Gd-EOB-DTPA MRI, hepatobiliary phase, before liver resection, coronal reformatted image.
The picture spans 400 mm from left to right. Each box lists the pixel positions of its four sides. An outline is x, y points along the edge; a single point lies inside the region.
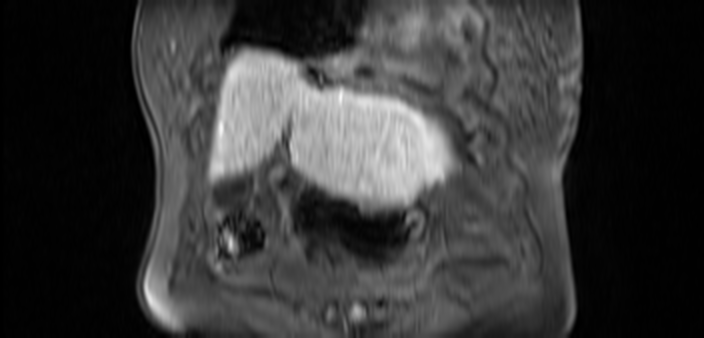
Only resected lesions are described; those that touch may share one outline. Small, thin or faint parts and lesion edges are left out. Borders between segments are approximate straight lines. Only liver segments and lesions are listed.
Segment II is seen at left=298, top=90, right=415, bottom=110. Segment III: left=290, top=111, right=453, bottom=210. Segment IV occupies outline (249, 53) (268, 53) (271, 58) (284, 58) (287, 63) (292, 63) (311, 93) (293, 112) (277, 146) (260, 163) (253, 163) (240, 173) (213, 173) (212, 149) (220, 130) (218, 91) (236, 59) (246, 58).